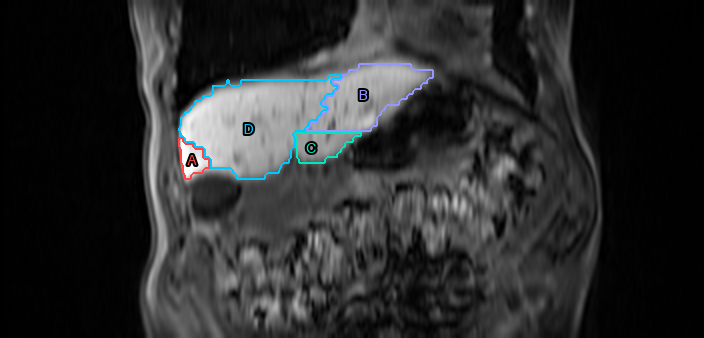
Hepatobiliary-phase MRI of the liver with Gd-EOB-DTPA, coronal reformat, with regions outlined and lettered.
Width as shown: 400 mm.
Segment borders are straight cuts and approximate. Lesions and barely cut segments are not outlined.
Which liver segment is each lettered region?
A: segment V
B: segment II
C: segment III
D: segment IV